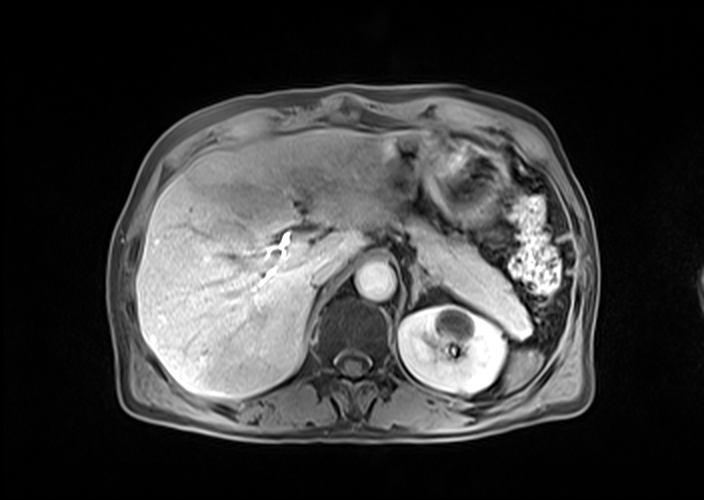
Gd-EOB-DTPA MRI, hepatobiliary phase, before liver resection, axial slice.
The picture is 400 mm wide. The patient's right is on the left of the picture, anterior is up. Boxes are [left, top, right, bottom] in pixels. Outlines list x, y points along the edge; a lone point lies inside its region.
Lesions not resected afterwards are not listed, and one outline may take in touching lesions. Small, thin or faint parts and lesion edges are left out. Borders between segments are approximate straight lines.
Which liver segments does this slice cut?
Segments I, III, IV, V and VI.
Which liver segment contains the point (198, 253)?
Segment V.
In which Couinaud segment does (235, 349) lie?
Segment VI.
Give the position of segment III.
Outline 316,130 347,130 378,138 395,136 393,153 385,162 385,173 377,190 379,211 357,229 346,229 326,221 314,209 296,136.